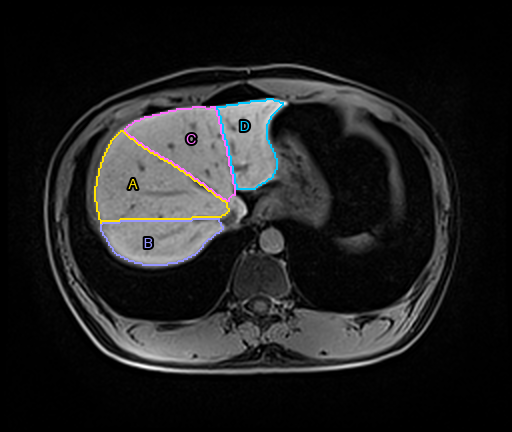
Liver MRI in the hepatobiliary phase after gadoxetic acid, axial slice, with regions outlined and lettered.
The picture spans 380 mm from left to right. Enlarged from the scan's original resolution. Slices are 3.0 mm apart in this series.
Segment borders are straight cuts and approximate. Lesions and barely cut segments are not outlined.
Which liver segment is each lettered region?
A: Couinaud segment VIII
B: Couinaud segment VII
C: Couinaud segment IV
D: Couinaud segment II